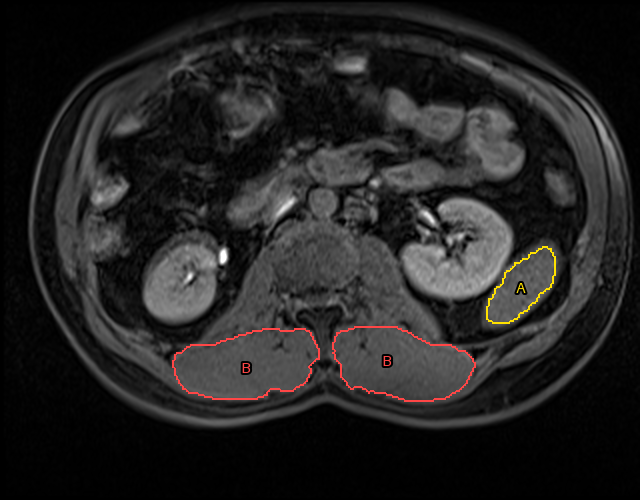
Liver MRI in the hepatobiliary phase after gadoxetic acid, axial image, with regions outlined and lettered.
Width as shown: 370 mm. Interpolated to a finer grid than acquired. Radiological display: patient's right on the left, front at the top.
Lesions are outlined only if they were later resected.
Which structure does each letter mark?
A: spleen
B: paraspinal muscle group